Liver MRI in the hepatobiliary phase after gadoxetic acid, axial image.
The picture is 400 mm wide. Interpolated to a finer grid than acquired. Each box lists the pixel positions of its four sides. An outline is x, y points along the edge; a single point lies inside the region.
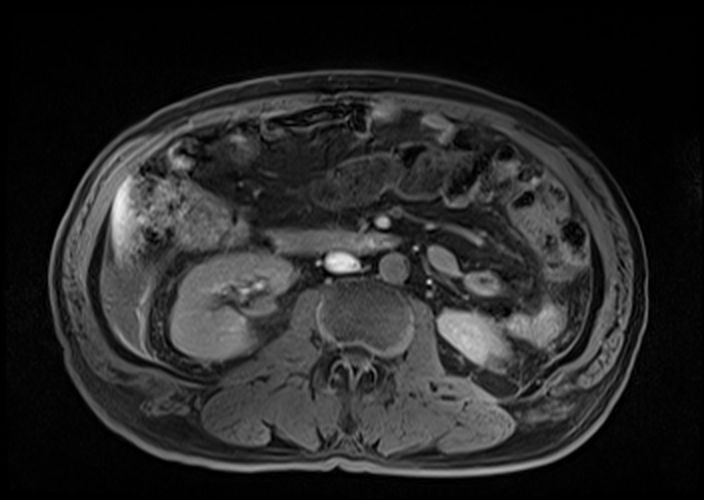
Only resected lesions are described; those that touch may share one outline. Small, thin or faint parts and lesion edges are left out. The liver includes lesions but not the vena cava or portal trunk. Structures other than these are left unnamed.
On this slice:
- Liver: (121, 207)
- Right back muscle group (paraspinal): left=200, top=370, right=337, bottom=451
- Left back muscle group (paraspinal): left=354, top=396, right=511, bottom=457
This slice passes through no resected lesion.